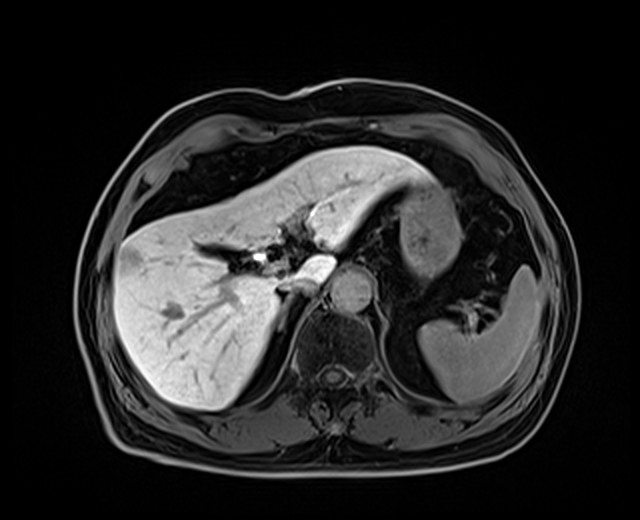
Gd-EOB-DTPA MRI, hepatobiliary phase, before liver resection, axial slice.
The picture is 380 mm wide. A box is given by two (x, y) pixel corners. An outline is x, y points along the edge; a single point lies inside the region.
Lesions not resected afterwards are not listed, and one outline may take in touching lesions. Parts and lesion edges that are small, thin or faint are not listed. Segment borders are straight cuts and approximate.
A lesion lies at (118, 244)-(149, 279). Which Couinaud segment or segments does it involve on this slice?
Segment V.
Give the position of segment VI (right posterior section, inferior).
Outline (272, 284) (275, 284) (277, 311) (269, 324) (261, 355) (237, 395) (219, 409) (188, 407) (162, 397) (136, 367) (118, 331) (116, 314).
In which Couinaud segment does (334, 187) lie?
Segment III (left lateral section, inferior).
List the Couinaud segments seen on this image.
Segments I, III, IV, V and VI.
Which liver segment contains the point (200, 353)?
Segment VI (right posterior section, inferior).
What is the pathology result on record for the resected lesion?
Hepatocellular carcinoma.